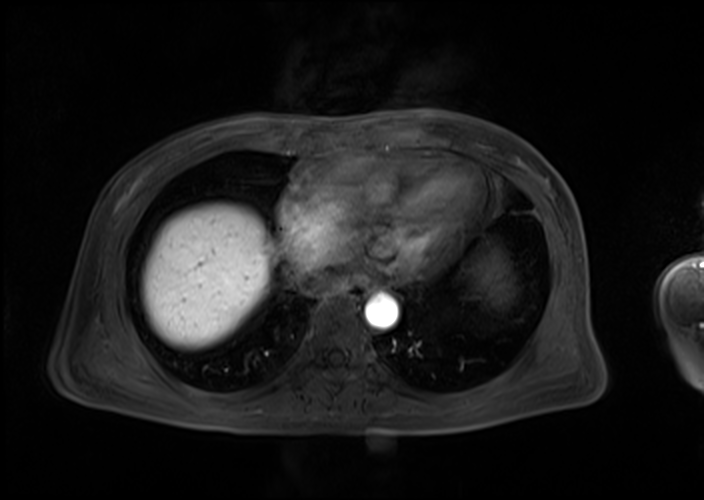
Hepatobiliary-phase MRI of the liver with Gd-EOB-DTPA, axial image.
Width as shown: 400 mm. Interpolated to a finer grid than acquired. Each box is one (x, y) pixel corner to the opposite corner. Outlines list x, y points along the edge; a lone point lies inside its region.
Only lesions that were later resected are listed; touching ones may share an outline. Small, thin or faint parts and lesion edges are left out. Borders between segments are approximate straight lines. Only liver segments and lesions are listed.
S4 occupies outline 200,206 231,206 251,214 263,230 265,247 188,211. S7 occupies outline 260,288 263,288 263,291 255,309 233,333 207,349 174,349 166,345 150,327 150,324. S8 is seen at outline 186,210 261,246 263,255 267,256 267,283 265,287 148,323 140,291 144,260 158,228 168,218.
This slice passes through no resected lesion.